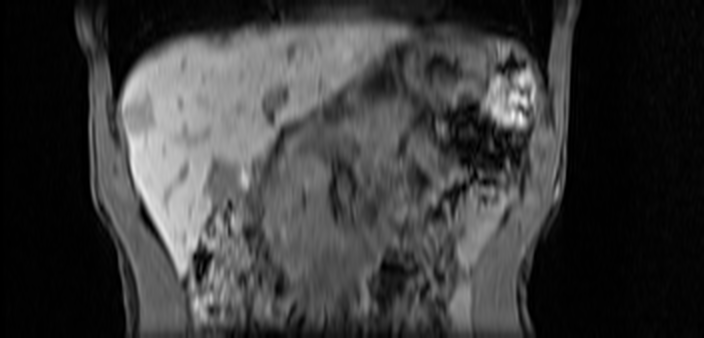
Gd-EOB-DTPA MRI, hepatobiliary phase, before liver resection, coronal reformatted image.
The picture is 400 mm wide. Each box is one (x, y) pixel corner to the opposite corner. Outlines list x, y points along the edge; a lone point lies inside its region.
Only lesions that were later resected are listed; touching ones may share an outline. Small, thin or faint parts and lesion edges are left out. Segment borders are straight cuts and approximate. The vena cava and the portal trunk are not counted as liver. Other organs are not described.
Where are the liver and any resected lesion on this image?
The liver occupies outline 337,21 402,26 407,35 391,41 360,73 347,78 320,105 295,120 276,120 288,104 288,89 275,89 263,96 261,109 273,135 248,163 213,159 207,180 211,209 181,274 132,172 122,114 122,96 132,70 177,37 288,32 291,26 335,26. Lesion: (124, 100) to (153, 136), located in S8 with extension into S5, measuring 23 mm on this slice.